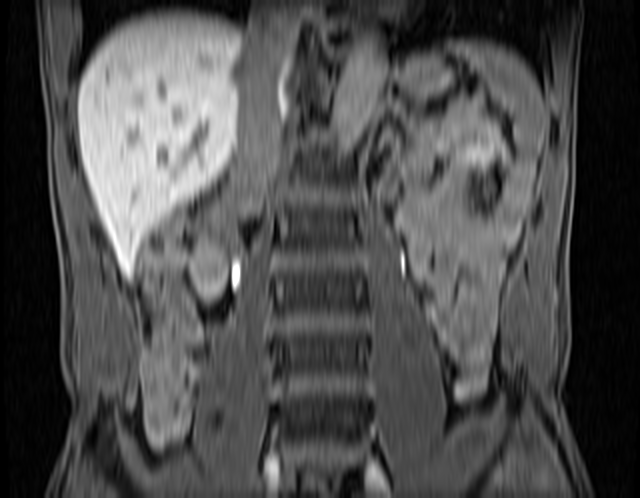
Preoperative liver MRI, hepatobiliary phase (gadoxetate), coronal reformatted image.
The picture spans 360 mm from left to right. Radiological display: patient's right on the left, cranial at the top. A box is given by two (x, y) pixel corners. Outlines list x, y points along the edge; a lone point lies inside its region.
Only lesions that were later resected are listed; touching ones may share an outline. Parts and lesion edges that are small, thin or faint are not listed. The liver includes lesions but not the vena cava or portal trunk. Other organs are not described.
Findings:
- Liver: outline (141, 12) (210, 12) (213, 19) (224, 19) (233, 26) (241, 38) (235, 76) (241, 122) (229, 172) (217, 175) (219, 185) (191, 192) (169, 213) (166, 223) (153, 223) (147, 241) (133, 256) (137, 266) (132, 273) (123, 273) (114, 259) (114, 244) (100, 228) (78, 154) (74, 101) (82, 70) (100, 38) (116, 31) (127, 19) (138, 19) and point (282, 97)
- Spleen: outline (445, 44) (502, 44) (528, 68) (545, 113) (545, 135) (532, 167) (518, 166) (520, 144) (512, 113) (506, 110) (508, 101) (492, 91) (482, 67) (465, 61) (456, 49) (445, 49)
No resected lesion lies on this slice.